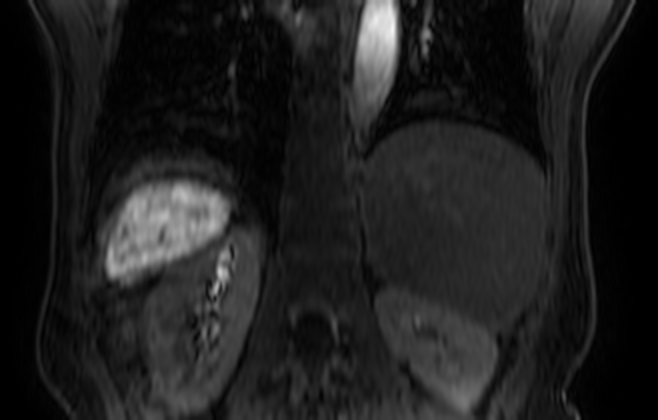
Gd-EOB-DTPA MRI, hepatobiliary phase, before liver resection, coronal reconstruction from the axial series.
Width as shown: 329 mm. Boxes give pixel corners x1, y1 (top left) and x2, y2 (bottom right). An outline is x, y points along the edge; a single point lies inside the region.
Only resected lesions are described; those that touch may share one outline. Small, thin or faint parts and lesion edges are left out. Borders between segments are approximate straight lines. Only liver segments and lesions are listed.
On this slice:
- Segment VI: x1=106 y1=184 x2=231 y2=283
No lesion that was later resected is cut by this slice.